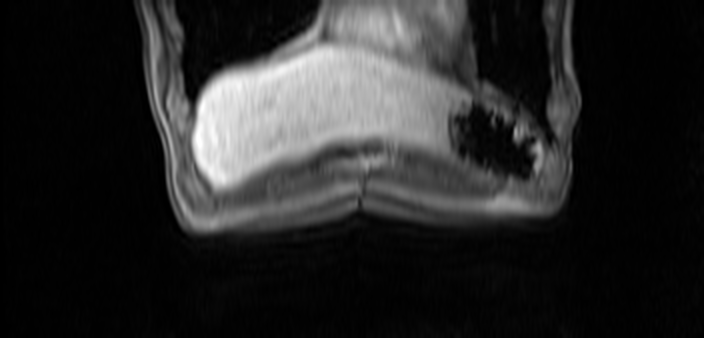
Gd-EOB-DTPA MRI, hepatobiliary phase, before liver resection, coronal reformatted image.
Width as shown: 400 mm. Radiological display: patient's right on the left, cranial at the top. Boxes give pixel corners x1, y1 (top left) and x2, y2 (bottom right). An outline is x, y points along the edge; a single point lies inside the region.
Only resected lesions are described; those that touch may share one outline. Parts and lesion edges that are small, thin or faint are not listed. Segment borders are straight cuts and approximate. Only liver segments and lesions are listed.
Findings:
- Couinaud segment II: (372, 77)
- Couinaud segment III: (420, 124)
- Couinaud segment IV: (264, 113)
- Couinaud segment V: (211, 153)